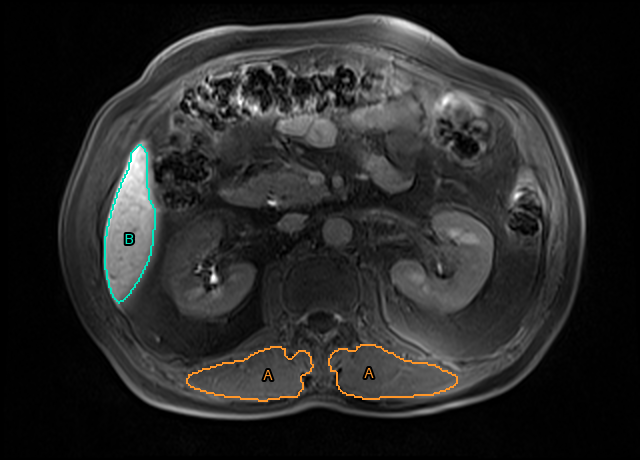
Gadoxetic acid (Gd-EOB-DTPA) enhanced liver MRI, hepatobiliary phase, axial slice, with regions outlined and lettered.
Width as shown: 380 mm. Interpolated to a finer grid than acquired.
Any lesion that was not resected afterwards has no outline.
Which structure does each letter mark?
A: paraspinal musculature
B: liver